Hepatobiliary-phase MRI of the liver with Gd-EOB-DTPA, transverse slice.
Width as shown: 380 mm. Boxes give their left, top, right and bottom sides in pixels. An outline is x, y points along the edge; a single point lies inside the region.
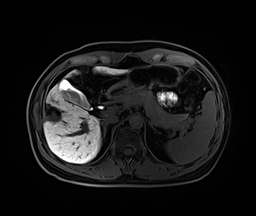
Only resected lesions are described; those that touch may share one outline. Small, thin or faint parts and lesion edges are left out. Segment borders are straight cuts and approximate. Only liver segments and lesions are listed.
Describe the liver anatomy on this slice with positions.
Couinaud segment III occupies outline (98, 66) (101, 66) (102, 67) (108, 67) (109, 68) (113, 68) (114, 69) (123, 69) (124, 70) (127, 70) (123, 73) (111, 74) (110, 73) (107, 73) (106, 72) (103, 72) (102, 71) (96, 70) (95, 68). Couinaud segment V: outline (55, 86) (56, 86) (59, 91) (60, 95) (68, 103) (80, 107) (90, 115) (93, 116) (98, 122) (98, 126) (88, 127) (88, 123) (86, 121) (82, 121) (79, 125) (80, 128) (45, 132) (44, 117) (46, 99) (50, 90). Couinaud segment VI lies at outline (93, 127) (99, 127) (99, 147) (95, 155) (85, 162) (70, 162) (58, 156) (50, 148) (45, 135) (45, 133) (47, 132) (75, 129) (80, 129) (79, 132) (82, 134) (86, 133) (89, 130) (89, 128). The focal liver lesion is seen at outline (46, 103) (49, 103) (52, 106) (55, 106) (60, 110) (61, 117) (58, 121) (49, 121) (45, 118), in Couinaud segment V, 33 mm across on this slice, hypointense relative to the liver.